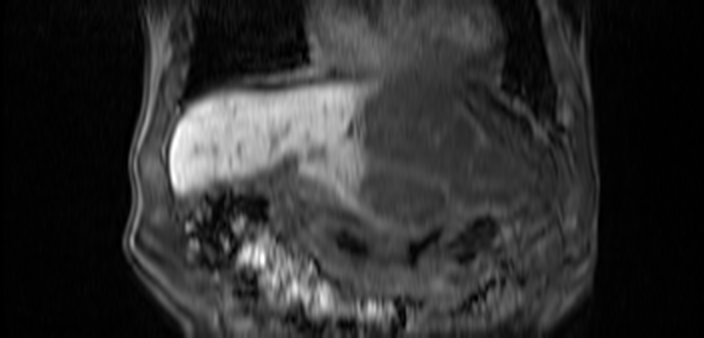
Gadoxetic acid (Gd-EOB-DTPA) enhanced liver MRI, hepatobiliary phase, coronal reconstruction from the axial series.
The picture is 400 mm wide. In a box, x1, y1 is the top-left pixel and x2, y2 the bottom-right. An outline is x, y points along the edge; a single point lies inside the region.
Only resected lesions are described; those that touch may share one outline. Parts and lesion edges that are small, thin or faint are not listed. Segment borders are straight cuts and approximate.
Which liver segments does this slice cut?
S2, S3 and S4.
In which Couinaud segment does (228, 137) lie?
S4.
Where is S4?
Outline 302,85 307,85 307,98 297,152 283,152 278,163 261,168 250,179 221,184 218,189 197,189 184,205 176,204 168,149 176,122 189,106 219,90 300,90.
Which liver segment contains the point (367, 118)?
S2.
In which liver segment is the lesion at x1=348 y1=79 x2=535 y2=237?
S2 and S3.
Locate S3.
Outline 297,158 514,158 517,164 534,164 535,178 514,205 453,210 447,200 438,221 415,221 420,231 387,237 382,226 353,221 334,199 330,184 293,179.
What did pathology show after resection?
Hepatocellular carcinoma.